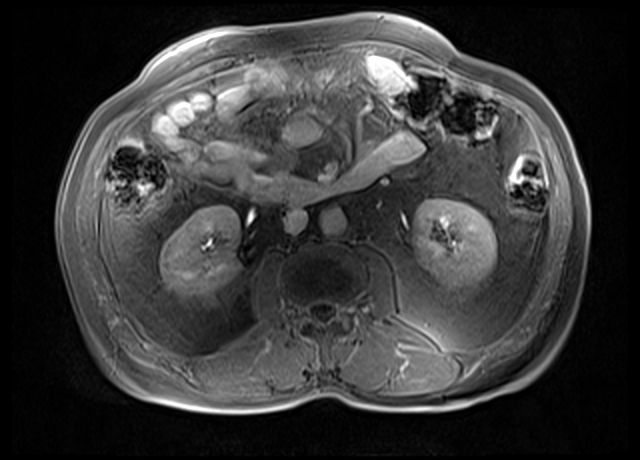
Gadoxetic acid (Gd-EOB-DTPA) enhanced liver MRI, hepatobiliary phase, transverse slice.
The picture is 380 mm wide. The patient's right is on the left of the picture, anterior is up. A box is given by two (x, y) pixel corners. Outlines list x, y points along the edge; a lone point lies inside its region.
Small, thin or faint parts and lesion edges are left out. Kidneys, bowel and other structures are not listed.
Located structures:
- Right paraspinal muscle group: outline (278, 334) (288, 340) (305, 342) (313, 348) (313, 367) (303, 372) (303, 383) (299, 387) (285, 391) (270, 389) (265, 395) (232, 395) (202, 387) (192, 379) (192, 364) (247, 352)
- Left paraspinal muscle group: outline (370, 328) (387, 336) (398, 348) (423, 348) (441, 354) (455, 364) (455, 379) (443, 387) (413, 393) (360, 391) (342, 383) (338, 379) (338, 368) (332, 361) (334, 344) (348, 334)